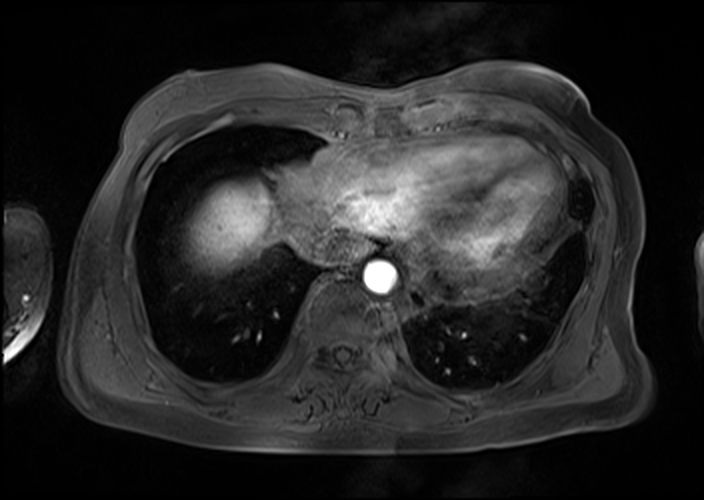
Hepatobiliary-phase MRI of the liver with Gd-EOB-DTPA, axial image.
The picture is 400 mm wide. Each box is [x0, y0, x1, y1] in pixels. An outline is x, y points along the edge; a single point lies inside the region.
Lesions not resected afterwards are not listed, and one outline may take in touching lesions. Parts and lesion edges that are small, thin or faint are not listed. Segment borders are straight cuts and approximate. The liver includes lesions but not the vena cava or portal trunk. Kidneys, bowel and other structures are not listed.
{"liver": "[188, 186, 275, 267]"}
No lesion that was later resected is cut by this slice.